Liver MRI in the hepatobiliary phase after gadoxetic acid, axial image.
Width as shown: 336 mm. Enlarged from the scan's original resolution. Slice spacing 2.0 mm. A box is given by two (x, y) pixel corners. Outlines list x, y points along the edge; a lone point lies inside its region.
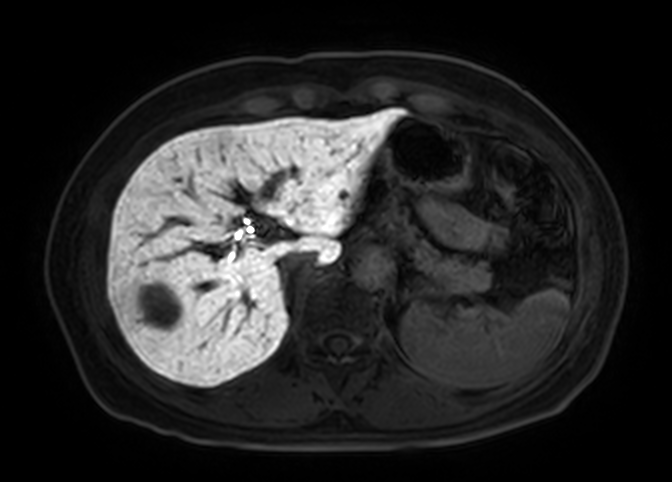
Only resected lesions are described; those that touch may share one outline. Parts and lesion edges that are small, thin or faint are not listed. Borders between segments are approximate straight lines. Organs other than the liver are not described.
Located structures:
- Segment I: outline (304, 234) (333, 236) (339, 240) (341, 251) (337, 259) (325, 265) (314, 265) (312, 262) (316, 254) (311, 251) (290, 251) (281, 257) (274, 255) (274, 248) (280, 242) (295, 240)
- Segment III: outline (396, 106) (407, 113) (391, 122) (367, 158) (349, 198) (343, 225) (335, 235) (302, 233) (279, 215) (262, 209) (262, 202) (274, 195) (276, 186) (270, 181) (252, 189) (242, 126) (282, 118) (335, 122)
- Segment IV: outline (216, 126) (243, 128) (251, 189) (234, 181) (227, 199) (245, 210) (257, 235) (130, 185) (136, 170) (166, 142)
- Segment V: outline (128, 184) (253, 234) (266, 246) (275, 246) (273, 267) (114, 307) (110, 299) (112, 220)
- Segment VI: outline (272, 268) (277, 274) (285, 312) (285, 329) (279, 343) (259, 363) (213, 385) (186, 383) (150, 367) (136, 353) (114, 313) (114, 308) (132, 302)
- Focal liver lesion: outline (150, 282) (165, 284) (181, 302) (181, 319) (171, 329) (148, 325) (140, 315) (140, 286); located in segment VI, extending into segment V; 27 mm across on this slice; darker than the surrounding parenchyma